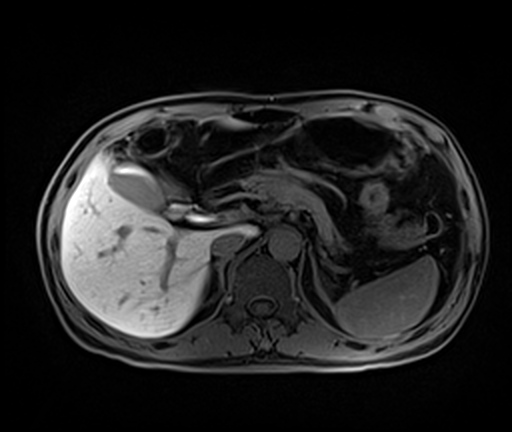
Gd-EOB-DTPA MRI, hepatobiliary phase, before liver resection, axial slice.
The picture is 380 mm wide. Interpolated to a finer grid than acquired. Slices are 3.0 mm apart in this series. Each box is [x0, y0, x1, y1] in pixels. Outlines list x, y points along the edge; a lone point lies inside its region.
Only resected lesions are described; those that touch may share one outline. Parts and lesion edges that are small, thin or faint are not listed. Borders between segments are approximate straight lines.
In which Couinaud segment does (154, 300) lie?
Segment VI (right posterior section, inferior).
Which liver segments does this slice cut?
Segments I, V and VI.